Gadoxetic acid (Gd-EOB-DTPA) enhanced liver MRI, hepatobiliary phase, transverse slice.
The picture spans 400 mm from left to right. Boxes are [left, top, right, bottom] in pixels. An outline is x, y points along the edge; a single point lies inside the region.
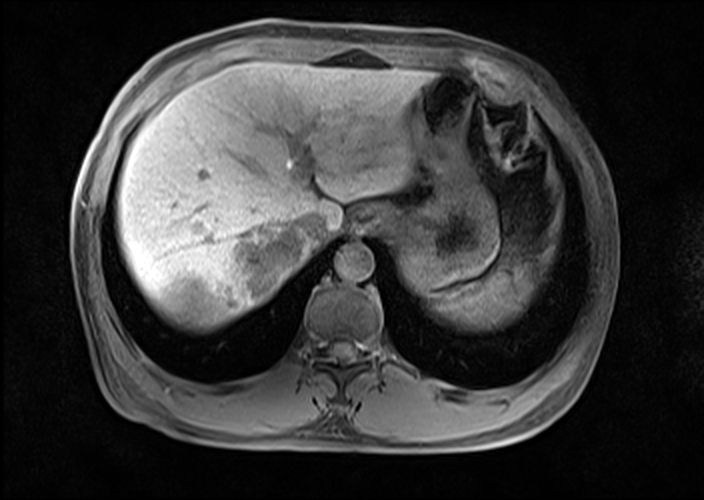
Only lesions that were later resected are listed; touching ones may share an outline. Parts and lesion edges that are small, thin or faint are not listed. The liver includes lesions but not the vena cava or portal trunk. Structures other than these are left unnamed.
{"liver": "[120, 62, 439, 329]", "spleen": "[448, 276, 527, 323]", "liver lesion": "outline 282,228 305,232 309,253 285,276 277,293 255,305 222,309 203,329 184,327 162,311 160,294 176,278 197,274 211,290 230,277 232,248 238,240; 93 mm across on this slice; hypointense to the surrounding liver"}